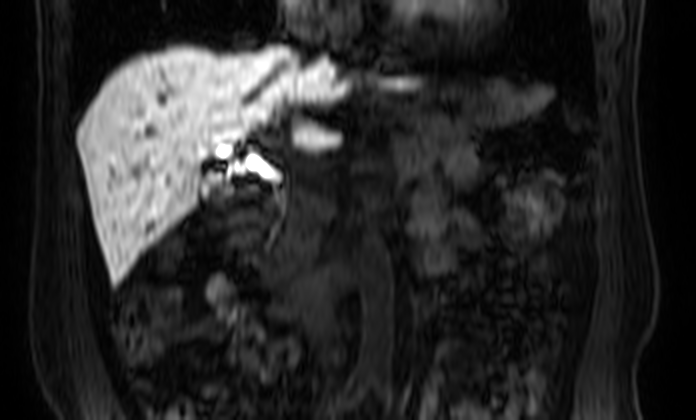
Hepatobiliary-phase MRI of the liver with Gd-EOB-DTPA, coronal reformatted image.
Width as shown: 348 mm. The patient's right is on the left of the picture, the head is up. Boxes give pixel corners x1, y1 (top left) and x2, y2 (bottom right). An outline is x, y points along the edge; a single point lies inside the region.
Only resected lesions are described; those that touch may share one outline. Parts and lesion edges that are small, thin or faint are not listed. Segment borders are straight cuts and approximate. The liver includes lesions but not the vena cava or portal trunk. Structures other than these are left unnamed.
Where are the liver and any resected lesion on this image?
Liver: outline 169,44 210,44 213,52 284,44 297,64 332,64 337,76 361,86 349,87 340,103 283,103 301,114 267,115 271,122 261,123 262,131 205,147 199,165 205,178 189,181 203,189 197,206 137,253 135,266 114,290 76,133 115,68 and box x1=294 y1=128 x2=343 y2=151 and box x1=354 y1=76 x2=421 y2=91.